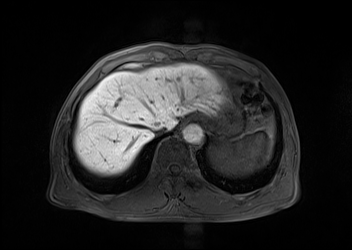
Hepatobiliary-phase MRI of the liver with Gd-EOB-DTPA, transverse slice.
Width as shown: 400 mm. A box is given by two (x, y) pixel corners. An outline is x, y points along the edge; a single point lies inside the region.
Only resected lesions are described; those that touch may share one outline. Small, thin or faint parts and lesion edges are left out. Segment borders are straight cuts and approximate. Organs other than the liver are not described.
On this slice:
- Segment 1: outline (168, 115) (173, 115) (173, 116) (178, 120) (178, 122) (171, 130) (167, 130) (166, 127) (162, 127) (158, 130) (152, 130) (152, 128) (156, 122) (160, 121)
- Segment 2: (156, 64)-(223, 118)
- Segment 4: outline (151, 67) (156, 68) (167, 112) (167, 115) (160, 120) (122, 72) (122, 71) (141, 72)
- Segment 7: outline (77, 117) (147, 129) (153, 133) (153, 137) (142, 145) (135, 158) (126, 168) (117, 172) (102, 173) (86, 166) (74, 152) (73, 137)
- Segment 8: outline (119, 70) (143, 99) (146, 105) (154, 113) (154, 115) (158, 118) (159, 120) (155, 121) (150, 129) (78, 116) (80, 104) (85, 98) (85, 96) (94, 89) (104, 78)